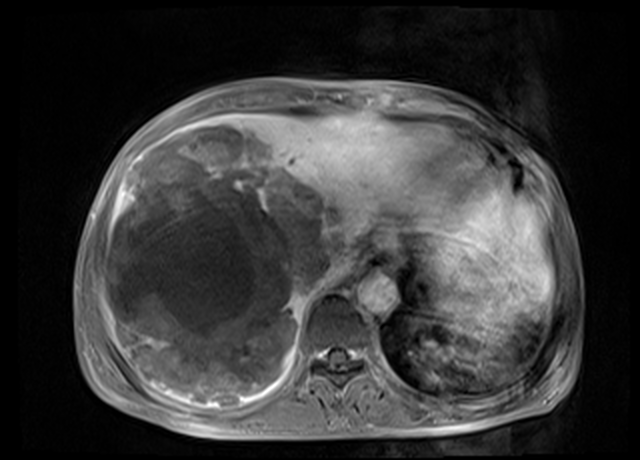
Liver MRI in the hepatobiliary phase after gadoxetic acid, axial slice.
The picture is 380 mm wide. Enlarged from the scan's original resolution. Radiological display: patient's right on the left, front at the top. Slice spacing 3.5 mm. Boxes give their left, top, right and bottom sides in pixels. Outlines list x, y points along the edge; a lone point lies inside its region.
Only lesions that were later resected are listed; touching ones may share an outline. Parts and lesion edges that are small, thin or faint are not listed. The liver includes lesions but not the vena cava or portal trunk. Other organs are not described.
The liver is seen at left=96, top=114, right=457, bottom=409 and left=422, top=188, right=555, bottom=343. Liver lesion: left=96, top=124, right=351, bottom=409, measuring 170 mm on this slice, hypointense to the surrounding liver.